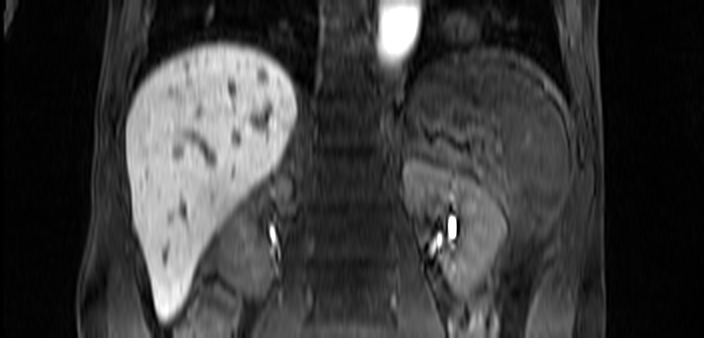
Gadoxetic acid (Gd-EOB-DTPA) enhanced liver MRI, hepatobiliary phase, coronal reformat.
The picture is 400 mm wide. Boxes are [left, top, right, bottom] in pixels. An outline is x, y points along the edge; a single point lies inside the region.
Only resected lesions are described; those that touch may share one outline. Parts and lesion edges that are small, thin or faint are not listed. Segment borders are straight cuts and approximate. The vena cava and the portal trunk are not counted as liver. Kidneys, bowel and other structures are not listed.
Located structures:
- Liver: [126, 42, 297, 321]
- Spleen: outline 492,59 515,74 526,74 557,112 567,143 565,172 557,191 558,205 535,205 528,191 514,183 506,167 504,122 480,85 470,77 471,63 490,63
This slice passes through no resected lesion.